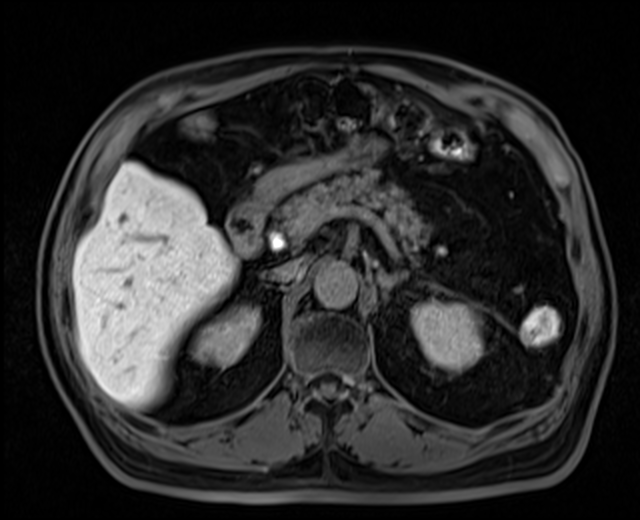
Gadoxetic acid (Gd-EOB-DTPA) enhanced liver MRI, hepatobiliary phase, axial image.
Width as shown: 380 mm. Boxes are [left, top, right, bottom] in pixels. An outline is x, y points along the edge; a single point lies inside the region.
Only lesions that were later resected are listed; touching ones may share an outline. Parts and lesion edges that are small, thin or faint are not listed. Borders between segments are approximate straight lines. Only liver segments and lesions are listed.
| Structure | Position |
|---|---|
| segment IV (left medial section) | outline 126,162 135,162 156,176 187,188 205,210 205,221 110,193 108,188 114,176 |
| segment V (right anterior section, inferior) | outline 108,194 200,222 207,220 221,234 231,255 239,260 233,291 207,315 76,319 74,268 78,244 82,236 100,221 |
| segment VI (right posterior section, inferior) | outline 164,316 205,317 187,330 177,355 173,356 171,363 165,364 165,393 149,409 122,405 96,381 86,365 76,322 |